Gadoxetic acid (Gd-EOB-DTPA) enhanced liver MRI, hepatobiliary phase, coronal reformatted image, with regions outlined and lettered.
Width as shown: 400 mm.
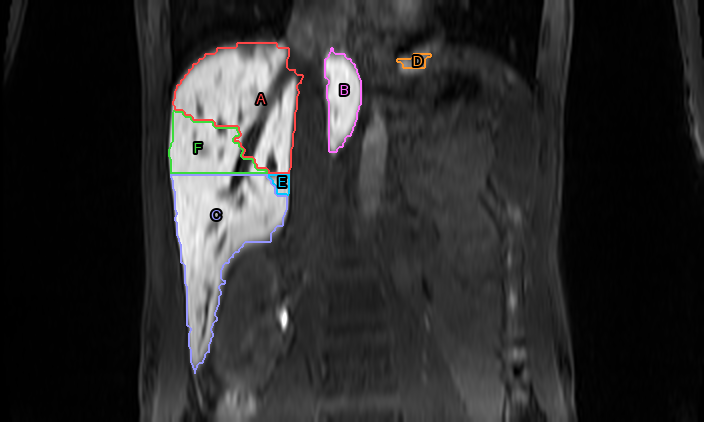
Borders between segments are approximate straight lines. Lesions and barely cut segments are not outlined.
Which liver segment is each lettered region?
A: segment VIII
B: segment I
C: segment VI
D: segment II
E: segment V
F: segment VII